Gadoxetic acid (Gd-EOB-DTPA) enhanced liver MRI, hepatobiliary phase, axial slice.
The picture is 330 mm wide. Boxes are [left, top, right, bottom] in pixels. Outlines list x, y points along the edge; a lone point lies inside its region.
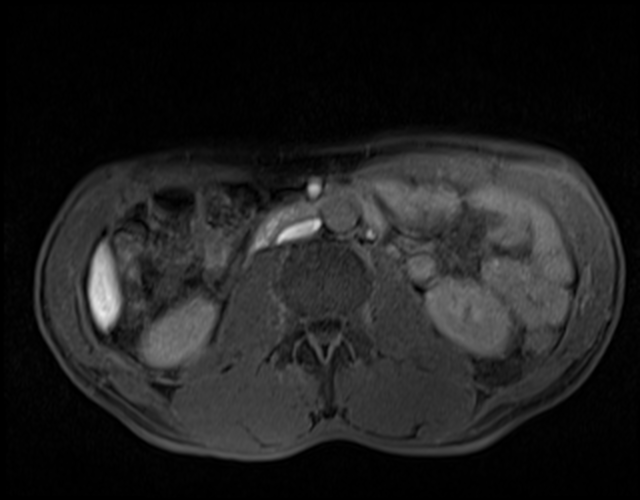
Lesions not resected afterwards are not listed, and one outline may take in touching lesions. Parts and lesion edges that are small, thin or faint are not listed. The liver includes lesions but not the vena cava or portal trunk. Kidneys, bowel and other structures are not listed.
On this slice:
- Liver: outline 102,242 107,242 111,271 117,291 121,294 121,317 107,333 100,329 92,317 86,285 90,262
- Right paraspinal muscle group (erector spinae): outline 250,364 271,364 276,370 295,364 313,378 315,407 309,412 311,423 303,433 275,443 262,443 257,437 251,441 222,441 186,427 176,417 172,404 180,390
- Left paraspinal muscle group (erector spinae): outline 376,360 407,364 465,388 471,394 469,417 455,429 431,437 420,437 419,427 409,433 386,433 354,423 338,403 336,378 354,362 371,366
No resected lesion lies on this slice.